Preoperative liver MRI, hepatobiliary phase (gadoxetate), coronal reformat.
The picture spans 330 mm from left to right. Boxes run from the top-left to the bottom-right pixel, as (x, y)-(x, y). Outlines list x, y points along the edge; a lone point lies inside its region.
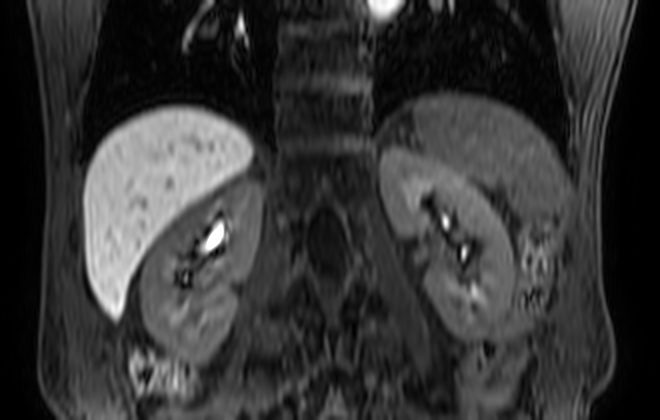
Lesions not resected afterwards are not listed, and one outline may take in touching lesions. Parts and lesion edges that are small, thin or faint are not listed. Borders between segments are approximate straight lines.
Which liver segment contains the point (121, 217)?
Couinaud segment VI.
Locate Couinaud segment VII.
(88, 108)-(251, 179).
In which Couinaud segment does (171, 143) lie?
Couinaud segment VII.
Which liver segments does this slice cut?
Couinaud segments VI and VII.